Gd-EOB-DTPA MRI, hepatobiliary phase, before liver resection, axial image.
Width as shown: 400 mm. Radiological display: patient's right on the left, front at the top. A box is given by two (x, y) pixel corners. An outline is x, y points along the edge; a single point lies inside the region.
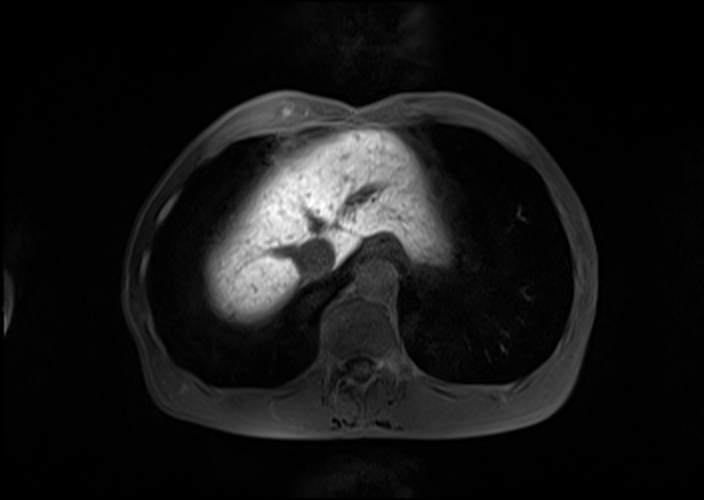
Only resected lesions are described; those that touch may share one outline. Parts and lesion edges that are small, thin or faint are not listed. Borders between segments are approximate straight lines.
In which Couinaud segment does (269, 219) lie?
Couinaud segment VIII.
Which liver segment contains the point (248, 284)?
Couinaud segment VII.
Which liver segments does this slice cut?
Couinaud segments I, II, IV, VII and VIII.